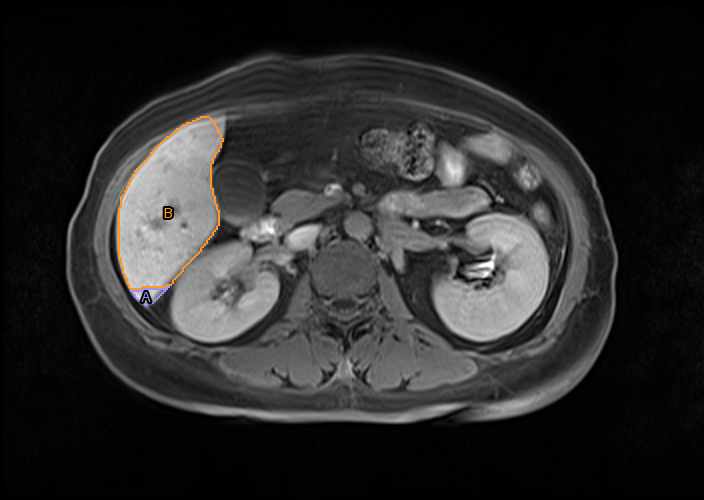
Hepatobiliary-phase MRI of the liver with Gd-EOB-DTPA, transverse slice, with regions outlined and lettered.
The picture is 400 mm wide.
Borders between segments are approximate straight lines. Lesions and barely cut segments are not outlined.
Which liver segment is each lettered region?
A: Couinaud segment VI
B: Couinaud segment V